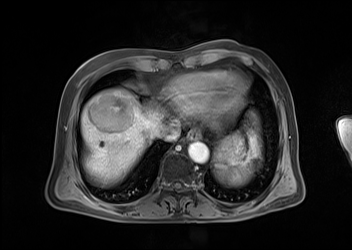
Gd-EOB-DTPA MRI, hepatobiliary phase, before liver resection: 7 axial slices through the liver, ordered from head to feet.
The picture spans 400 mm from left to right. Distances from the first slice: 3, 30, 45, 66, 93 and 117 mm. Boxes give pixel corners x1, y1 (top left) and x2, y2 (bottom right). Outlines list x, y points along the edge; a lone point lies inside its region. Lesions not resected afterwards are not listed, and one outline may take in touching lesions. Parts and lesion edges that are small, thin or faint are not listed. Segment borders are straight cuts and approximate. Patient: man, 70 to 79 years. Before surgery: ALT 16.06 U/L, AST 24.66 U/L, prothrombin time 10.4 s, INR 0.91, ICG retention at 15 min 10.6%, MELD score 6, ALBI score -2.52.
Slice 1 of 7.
Cuts Couinaud segments IV, VII and VIII. Liver lesion at x1=88 y1=94 x2=136 y2=134, located in Couinaud segment VIII, extending into Couinaud segment IV, longest diameter 57 mm here, darker than the surrounding parenchyma.
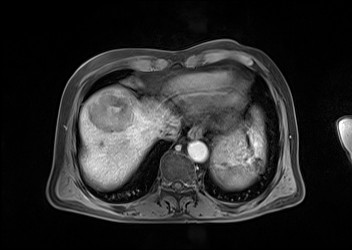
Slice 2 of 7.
Cuts Couinaud segments IV, VII and VIII. Liver lesion at x1=88 y1=93 x2=134 y2=132, located in Couinaud segment VIII, extending into Couinaud segment IV, longest diameter 55 mm here, hypointense to the surrounding liver.
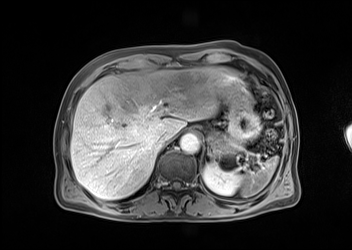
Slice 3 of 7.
Cuts Couinaud segments I, II, IV, VII and VIII. Liver lesion at x1=106 y1=104 x2=110 y2=110, located in Couinaud segment VIII, measuring 8 mm on this slice, darker than the surrounding parenchyma.
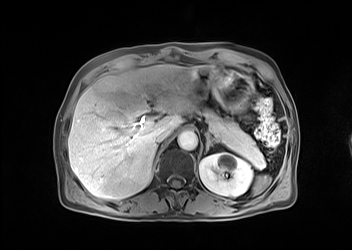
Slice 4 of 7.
Cuts Couinaud segments I, III, IV, V and VI.
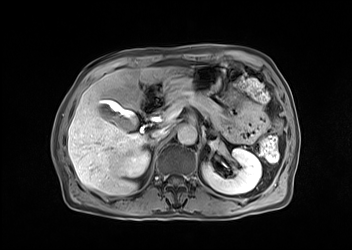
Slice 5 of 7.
Cuts Couinaud segments III, IV, V and VI.
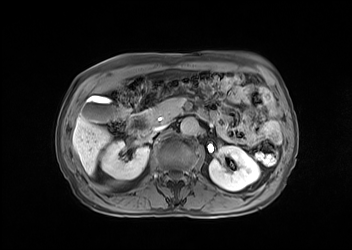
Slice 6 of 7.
Cuts the liver.
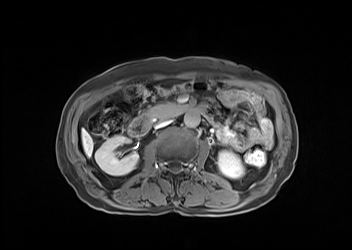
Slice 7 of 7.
Cuts the liver.
Summary: liver lesion in Couinaud segment VIII with extension into Couinaud segment IV, up to 57 mm across; later resected. Histology of the resected specimen: hepatocellular carcinoma. Non-tumoral liver on pathology: fibrosis or cirrhosis.
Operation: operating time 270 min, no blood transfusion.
No post-hepatectomy liver failure of grade B or C was recorded.